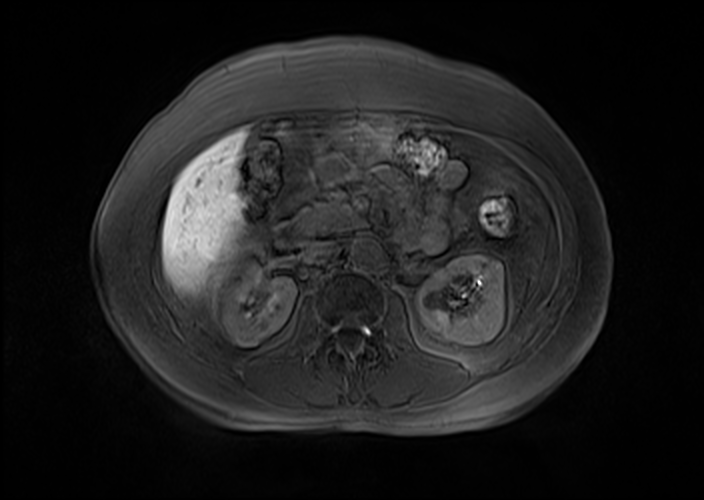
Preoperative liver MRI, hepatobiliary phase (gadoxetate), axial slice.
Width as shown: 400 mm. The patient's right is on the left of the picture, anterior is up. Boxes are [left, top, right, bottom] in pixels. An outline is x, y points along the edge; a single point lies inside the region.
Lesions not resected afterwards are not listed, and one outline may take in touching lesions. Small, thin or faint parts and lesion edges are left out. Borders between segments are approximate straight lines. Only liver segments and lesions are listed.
Segment 5 lies at (204, 195). Segment 6: (189, 254).
No lesion that was later resected is cut by this slice.